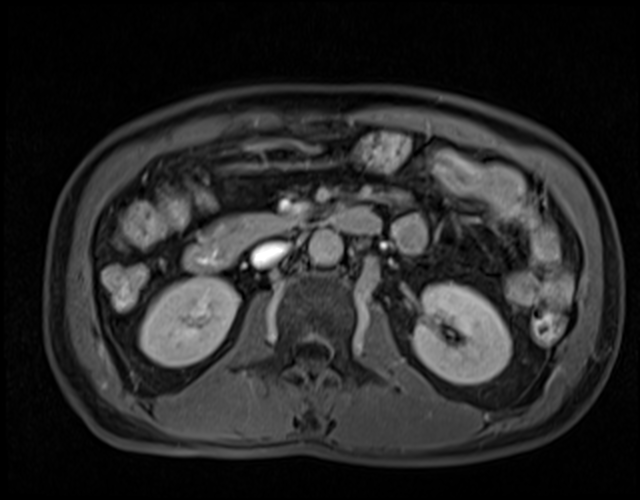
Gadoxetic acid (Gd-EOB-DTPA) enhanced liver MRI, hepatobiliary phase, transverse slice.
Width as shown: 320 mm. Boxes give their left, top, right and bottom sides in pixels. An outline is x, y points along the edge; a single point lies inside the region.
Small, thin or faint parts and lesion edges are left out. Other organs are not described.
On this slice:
- Right paraspinal muscle group: outline (228, 374) (257, 376) (266, 386) (295, 386) (303, 404) (301, 415) (295, 420) (295, 431) (283, 439) (202, 439) (172, 431) (156, 419) (156, 408) (162, 398) (183, 394)
- Left paraspinal muscle group: outline (368, 382) (473, 410) (479, 427) (461, 439) (433, 447) (344, 445) (330, 437) (332, 426) (324, 423) (320, 411) (322, 396) (330, 388) (351, 392)